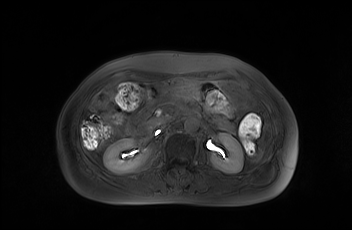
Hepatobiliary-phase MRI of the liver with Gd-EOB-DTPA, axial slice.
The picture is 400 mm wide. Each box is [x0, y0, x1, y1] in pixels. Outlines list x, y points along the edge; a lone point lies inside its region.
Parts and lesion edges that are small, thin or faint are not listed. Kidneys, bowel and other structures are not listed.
On this slice:
- Right back muscle group (paraspinal): (150, 181)
- Left back muscle group (paraspinal): (201, 182)